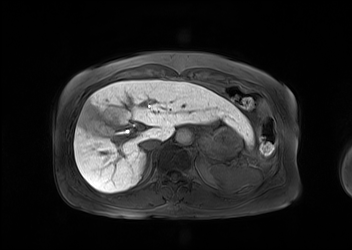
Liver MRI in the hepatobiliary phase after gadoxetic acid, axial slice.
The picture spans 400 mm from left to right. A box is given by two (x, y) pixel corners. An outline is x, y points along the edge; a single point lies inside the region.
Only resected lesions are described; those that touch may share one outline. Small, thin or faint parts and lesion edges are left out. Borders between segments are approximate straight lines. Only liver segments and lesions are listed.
Couinaud segment I: outline (161, 126) (172, 126) (174, 128) (172, 134) (164, 140) (160, 140) (156, 138) (149, 138) (144, 140) (141, 139) (140, 136) (143, 132) (152, 127). Couinaud segment III: outline (147, 80) (185, 82) (200, 86) (223, 98) (248, 120) (253, 135) (253, 143) (247, 144) (246, 140) (221, 117) (205, 122) (185, 122) (173, 126) (153, 126) (133, 118) (134, 102) (128, 95) (125, 82). Couinaud segment IV: outline (118, 82) (124, 82) (127, 93) (126, 101) (122, 104) (122, 108) (130, 113) (127, 122) (85, 105) (87, 100) (95, 92). Couinaud segment VII lies at outline (137, 146) (144, 158) (140, 177) (135, 184) (123, 190) (108, 192) (95, 188) (85, 179) (76, 163) (75, 155) (106, 152). Couinaud segment VIII is seen at outline (84, 106) (126, 123) (121, 123) (115, 128) (113, 137) (116, 143) (122, 146) (137, 137) (139, 137) (141, 140) (136, 146) (75, 154) (75, 130).